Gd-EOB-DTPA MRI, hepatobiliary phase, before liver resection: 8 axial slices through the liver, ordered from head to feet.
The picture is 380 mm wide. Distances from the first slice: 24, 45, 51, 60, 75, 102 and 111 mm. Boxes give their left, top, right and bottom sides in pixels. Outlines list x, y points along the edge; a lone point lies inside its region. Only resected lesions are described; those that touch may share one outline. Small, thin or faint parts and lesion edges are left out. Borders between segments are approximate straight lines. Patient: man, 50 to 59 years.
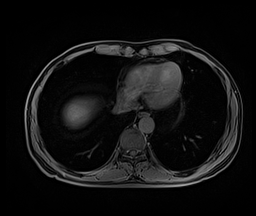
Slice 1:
Cuts segment 8.
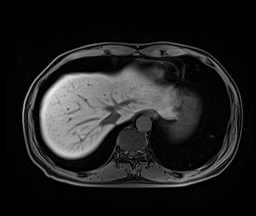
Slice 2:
Cuts segments 1, 2, 4, 7 and 8.
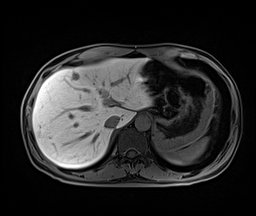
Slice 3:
Cuts segments 1, 2, 4, 7 and 8. Lesion 1 at left=36, top=131, right=41, bottom=136, lying in segment 8, 9 mm across on this slice. Lesion 2 at left=72, top=72, right=79, bottom=80, lying in segment 4, measuring 14 mm on this slice, hypointense relative to the liver.
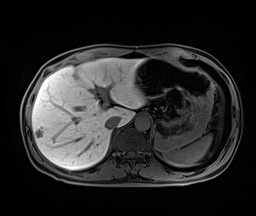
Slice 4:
Cuts segments 1, 3, 4, 7 and 8. Lesion 1 at left=35, top=128, right=42, bottom=138, lying in segment 8, longest diameter 16 mm here, hypointense to the surrounding liver. Lesion 2 at left=72, top=72, right=79, bottom=79, in segment 4, 13 mm across on this slice, hypointense to the surrounding liver.
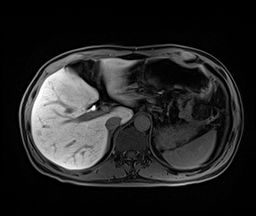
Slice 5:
Cuts segments 1, 3, 4, 5 and 6. Lesion 1 at left=35, top=130, right=41, bottom=136, lying in segment 5, longest diameter 11 mm here.
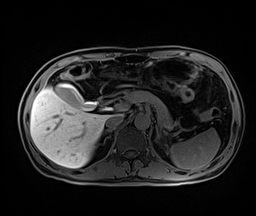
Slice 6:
Cuts segments 5 and 6.
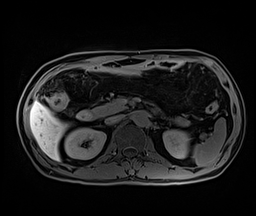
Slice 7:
Cuts segments 5 and 6.
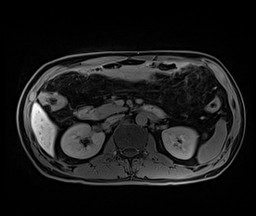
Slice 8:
Cuts the liver.
Overall: lesion 1 in segment 8, partly also segment 5, up to 16 mm across; lesion 2 in segment 4, up to 14 mm across; later resected. Pathology result on record: hepatic metastasis.